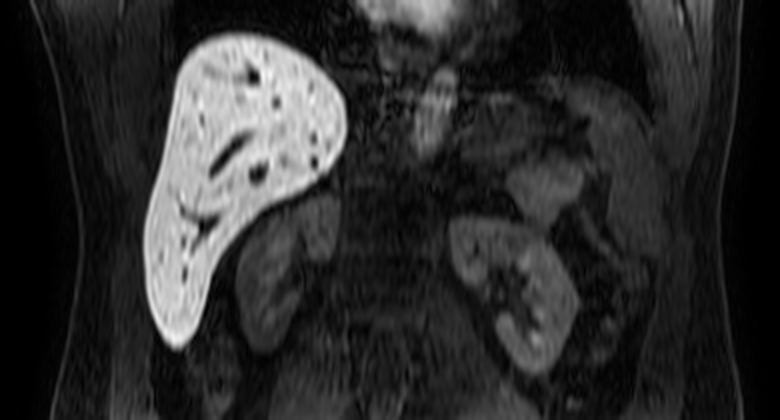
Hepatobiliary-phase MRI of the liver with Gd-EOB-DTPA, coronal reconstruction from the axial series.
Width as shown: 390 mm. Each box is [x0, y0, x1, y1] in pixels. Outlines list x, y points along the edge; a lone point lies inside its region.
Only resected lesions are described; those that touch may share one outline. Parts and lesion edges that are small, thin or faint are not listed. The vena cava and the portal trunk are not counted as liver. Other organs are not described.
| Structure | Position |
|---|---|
| liver | [142, 32, 347, 351] |
| spleen | outline 581,92 616,96 645,141 653,174 659,177 653,186 661,213 659,238 650,251 620,250 622,237 616,234 610,210 612,173 594,146 592,121 580,101 572,98 |
This slice passes through no resected lesion.